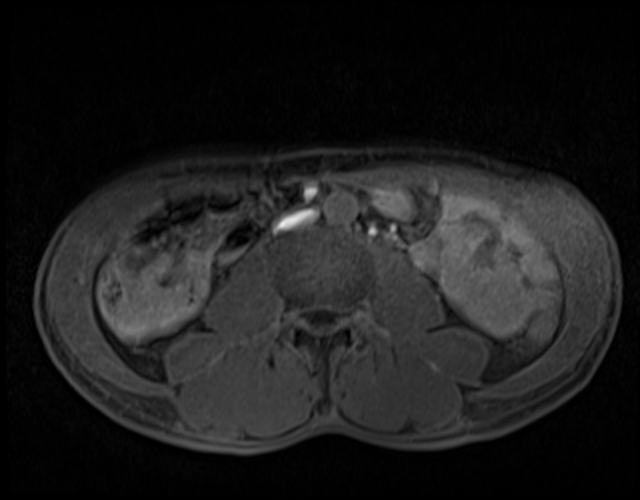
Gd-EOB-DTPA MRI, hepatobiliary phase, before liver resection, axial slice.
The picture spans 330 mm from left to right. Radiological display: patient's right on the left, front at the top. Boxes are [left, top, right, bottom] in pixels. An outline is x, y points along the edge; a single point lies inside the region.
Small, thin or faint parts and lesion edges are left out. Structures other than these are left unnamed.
{"right paraspinal muscle group": "(235, 396)", "left paraspinal muscle group": "[340, 348, 461, 431]"}